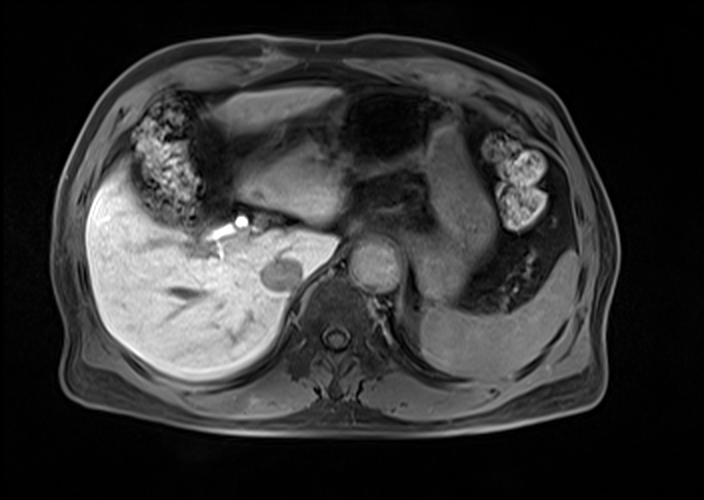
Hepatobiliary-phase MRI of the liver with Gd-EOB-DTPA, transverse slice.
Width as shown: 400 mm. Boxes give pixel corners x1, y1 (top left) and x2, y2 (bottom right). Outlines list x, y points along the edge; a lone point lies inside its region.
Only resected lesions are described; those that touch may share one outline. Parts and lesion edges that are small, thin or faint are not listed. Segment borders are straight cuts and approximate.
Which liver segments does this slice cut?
Segments 1, 3, 5 and 6.
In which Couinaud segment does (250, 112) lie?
Segment 3.
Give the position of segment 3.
Outline 268,88 341,88 341,93 259,133 230,133 220,127 216,112 228,98 and outline 304,144 317,144 345,196 341,209 325,225 240,201 236,190 248,178 263,172 272,162.
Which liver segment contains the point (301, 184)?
Segment 3.
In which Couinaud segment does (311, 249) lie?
Segment 1.